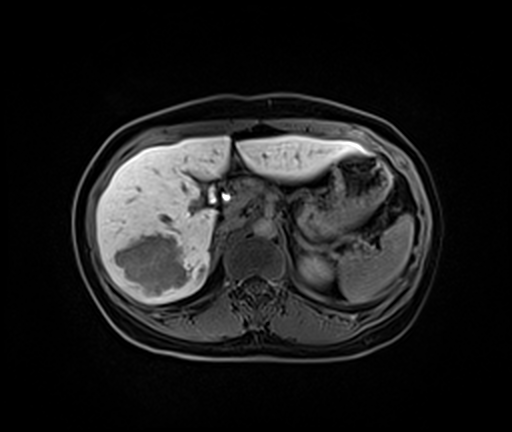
Hepatobiliary-phase MRI of the liver with Gd-EOB-DTPA, axial image.
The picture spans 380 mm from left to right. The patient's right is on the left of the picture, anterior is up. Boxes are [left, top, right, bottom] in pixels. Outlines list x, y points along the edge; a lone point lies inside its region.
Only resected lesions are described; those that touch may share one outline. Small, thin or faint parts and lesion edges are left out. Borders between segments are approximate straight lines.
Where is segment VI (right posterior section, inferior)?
Outline 96,220 211,226 211,237 207,246 207,273 201,285 189,295 163,303 148,303 132,297 112,279 102,261.
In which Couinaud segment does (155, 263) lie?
Segment VI (right posterior section, inferior).
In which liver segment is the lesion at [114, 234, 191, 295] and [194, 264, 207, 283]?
Segment VI.
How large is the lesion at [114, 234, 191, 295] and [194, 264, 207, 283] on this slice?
About 61 mm (largest piece).
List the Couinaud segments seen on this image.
Segments III, IV, V and VI.
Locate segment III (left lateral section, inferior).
Outline 274,136 343,140 357,144 359,149 330,161 317,173 307,177 280,177 252,169 242,157 238,142.